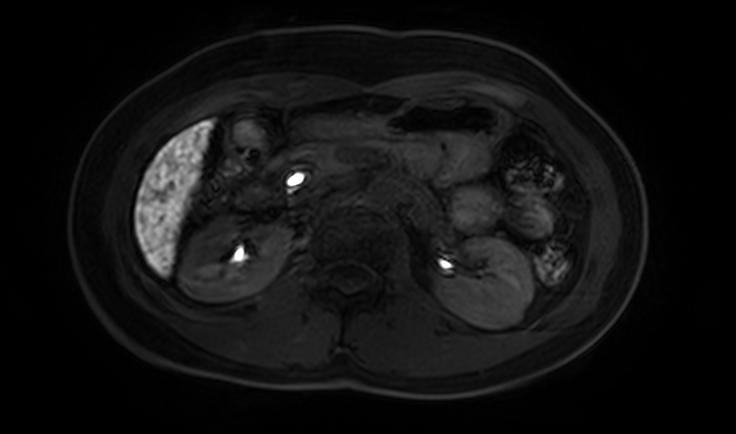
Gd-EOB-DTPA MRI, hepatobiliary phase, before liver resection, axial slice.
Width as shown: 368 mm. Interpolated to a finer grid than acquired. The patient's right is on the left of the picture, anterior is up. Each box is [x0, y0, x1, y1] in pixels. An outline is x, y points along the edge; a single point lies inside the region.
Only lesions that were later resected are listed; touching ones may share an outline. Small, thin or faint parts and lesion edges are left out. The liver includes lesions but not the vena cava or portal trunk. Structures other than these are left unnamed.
Located structures:
- Liver: outline 200,122 211,122 213,127 203,159 195,168 183,198 181,219 171,240 171,275 164,277 150,267 134,235 134,208 144,172 164,144 184,128
- Right back muscle group (paraspinal): [190, 284, 337, 363]
- Left back muscle group (paraspinal): [352, 300, 503, 371]
No lesion that was later resected is cut by this slice.